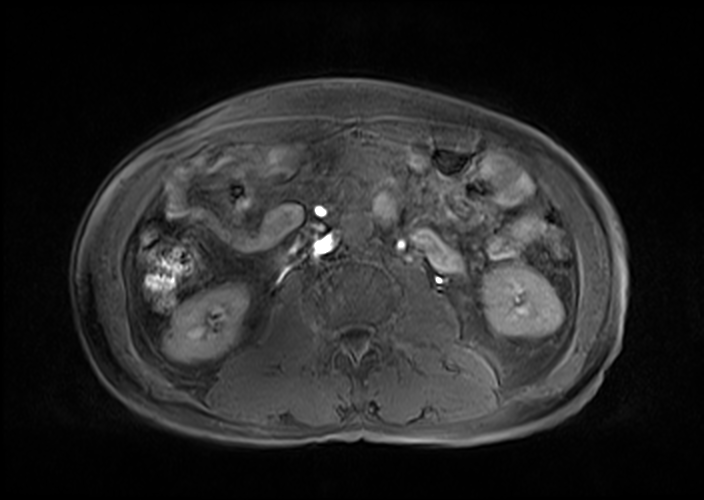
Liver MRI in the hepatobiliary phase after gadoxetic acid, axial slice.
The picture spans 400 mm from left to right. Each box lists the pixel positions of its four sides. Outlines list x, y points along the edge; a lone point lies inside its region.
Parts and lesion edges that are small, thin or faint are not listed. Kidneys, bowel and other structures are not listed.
On this slice:
- Right paraspinal muscle group: (313, 402)
- Left paraspinal muscle group: (402, 394)